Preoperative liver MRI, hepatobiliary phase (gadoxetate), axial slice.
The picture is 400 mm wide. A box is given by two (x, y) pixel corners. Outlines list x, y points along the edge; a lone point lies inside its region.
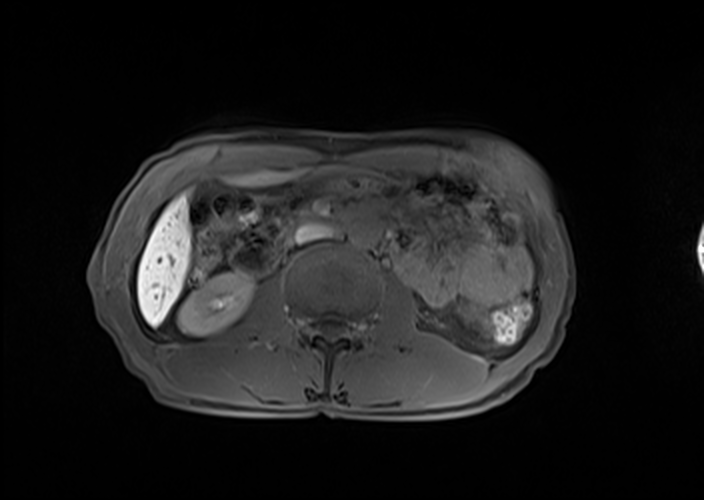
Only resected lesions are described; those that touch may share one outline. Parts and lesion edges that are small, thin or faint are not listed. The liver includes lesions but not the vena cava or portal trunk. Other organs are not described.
Anatomy and findings:
- Liver: outline (184, 190) (187, 190) (189, 204) (189, 271) (183, 289) (165, 319) (159, 327) (152, 327) (144, 319) (138, 303) (138, 268) (154, 226)
- Right paraspinal musculature: outline (256, 348) (281, 348) (311, 356) (319, 364) (319, 389) (306, 389) (299, 405) (284, 405) (271, 399) (258, 401) (257, 397) (253, 401) (220, 399) (182, 379) (174, 363) (176, 356) (190, 352) (245, 352)
- Left paraspinal musculature: outline (376, 350) (389, 350) (420, 362) (459, 360) (479, 370) (479, 381) (473, 389) (447, 401) (352, 403) (346, 392) (334, 385) (332, 370) (342, 356) (369, 358)
No resected lesion lies on this slice.